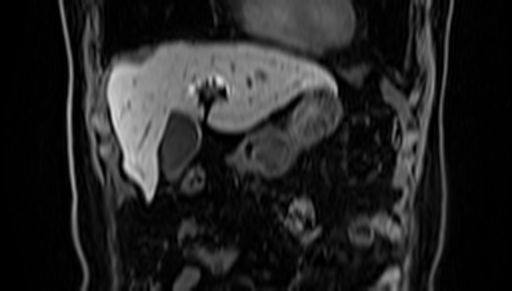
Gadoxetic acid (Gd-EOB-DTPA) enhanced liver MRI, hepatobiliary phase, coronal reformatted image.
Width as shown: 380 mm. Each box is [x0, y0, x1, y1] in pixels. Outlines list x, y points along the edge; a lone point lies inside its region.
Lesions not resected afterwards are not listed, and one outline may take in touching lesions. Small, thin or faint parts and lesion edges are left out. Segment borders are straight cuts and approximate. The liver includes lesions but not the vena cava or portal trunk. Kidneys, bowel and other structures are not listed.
{"liver": "outline 177,40 281,49 293,57 307,57 325,69 333,83 303,88 249,128 216,128 208,120 210,110 217,101 228,99 228,86 222,80 207,80 195,90 201,116 171,110 157,146 155,188 147,197 124,168 124,150 114,128 108,86 120,61 136,65"}
No resected lesion lies on this slice.